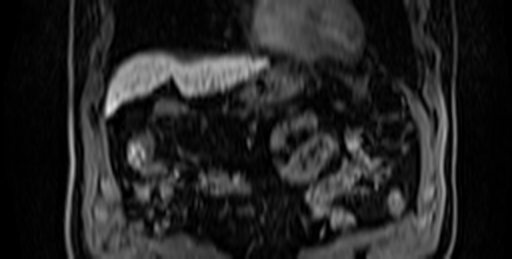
Liver MRI in the hepatobiliary phase after gadoxetic acid, coronal reformat.
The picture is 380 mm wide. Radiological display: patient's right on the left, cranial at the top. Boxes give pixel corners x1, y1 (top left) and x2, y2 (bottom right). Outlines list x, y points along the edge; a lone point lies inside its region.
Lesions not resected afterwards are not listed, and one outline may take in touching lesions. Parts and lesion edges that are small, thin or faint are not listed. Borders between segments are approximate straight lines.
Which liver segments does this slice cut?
Segments II, III and IV.
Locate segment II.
Outline 200,57 263,57 267,63 264,68 253,72 244,80 178,80 190,61 198,61.
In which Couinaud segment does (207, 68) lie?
Segment II.